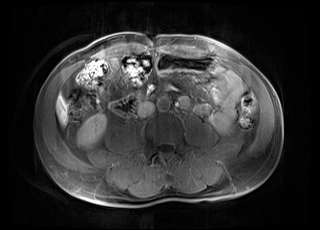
Gadoxetic acid (Gd-EOB-DTPA) enhanced liver MRI, hepatobiliary phase, axial slice.
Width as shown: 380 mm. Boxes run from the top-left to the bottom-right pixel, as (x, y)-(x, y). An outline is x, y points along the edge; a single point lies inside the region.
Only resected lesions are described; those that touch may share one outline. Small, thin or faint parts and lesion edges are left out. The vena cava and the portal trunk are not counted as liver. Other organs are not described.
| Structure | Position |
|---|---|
| liver | (57, 96)-(66, 124) |
| right paraspinal muscle group | (107, 160)-(159, 196) |
| left paraspinal muscle group | (172, 156)-(222, 194) |
No lesion that was later resected is cut by this slice.